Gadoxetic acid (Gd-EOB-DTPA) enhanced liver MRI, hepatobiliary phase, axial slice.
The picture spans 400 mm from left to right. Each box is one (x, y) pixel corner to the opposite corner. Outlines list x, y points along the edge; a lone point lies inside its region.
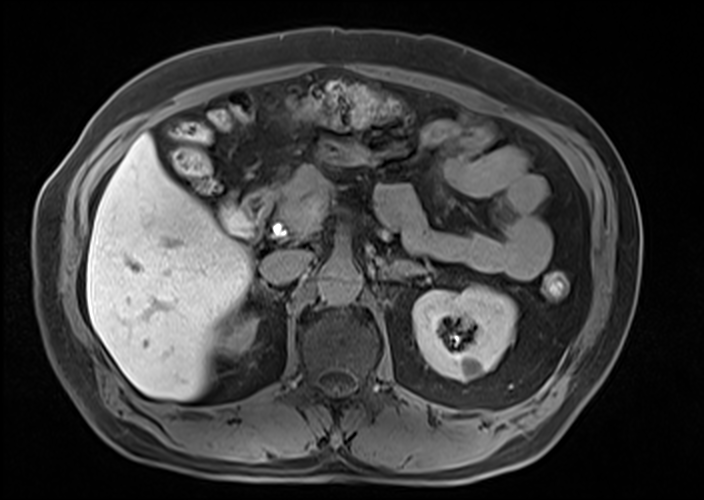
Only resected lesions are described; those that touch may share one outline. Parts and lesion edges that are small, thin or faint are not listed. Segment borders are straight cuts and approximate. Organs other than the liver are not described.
Segment V (right anterior section, inferior): outline 144,132 149,134 155,159 167,179 195,200 209,214 217,229 243,250 247,258 247,283 243,289 88,295 88,252 100,200 118,166. Segment VI (right posterior section, inferior) occupies outline 222,290 243,290 243,293 213,322 205,354 203,387 187,399 156,397 136,387 98,335 88,309 88,296.